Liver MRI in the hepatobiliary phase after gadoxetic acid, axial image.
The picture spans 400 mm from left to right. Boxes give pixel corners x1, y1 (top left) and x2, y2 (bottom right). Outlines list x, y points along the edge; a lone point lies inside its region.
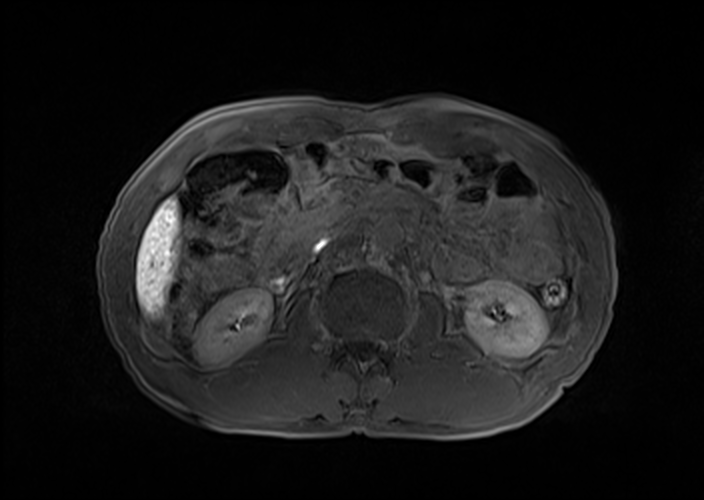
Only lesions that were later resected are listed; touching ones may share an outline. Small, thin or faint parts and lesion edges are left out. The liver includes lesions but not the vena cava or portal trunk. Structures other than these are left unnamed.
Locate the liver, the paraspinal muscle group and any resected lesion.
Liver: outline 174,194 179,194 181,204 181,249 167,294 165,317 150,319 140,307 136,293 136,254 152,214. Right paraspinal muscle group: outline 312,356 323,358 317,376 320,380 341,374 355,386 353,397 337,406 337,421 330,421 327,415 303,419 230,415 212,403 206,391 210,374 235,372 242,364. Left paraspinal muscle group: outline 410,364 497,366 511,380 513,399 497,417 471,425 436,425 391,417 383,423 374,423 378,402 375,399 366,401 364,382 387,378 391,384 394,368.
No resected lesion lies on this slice.